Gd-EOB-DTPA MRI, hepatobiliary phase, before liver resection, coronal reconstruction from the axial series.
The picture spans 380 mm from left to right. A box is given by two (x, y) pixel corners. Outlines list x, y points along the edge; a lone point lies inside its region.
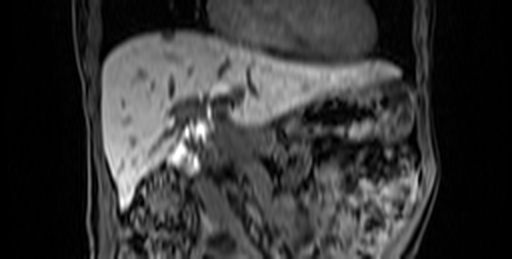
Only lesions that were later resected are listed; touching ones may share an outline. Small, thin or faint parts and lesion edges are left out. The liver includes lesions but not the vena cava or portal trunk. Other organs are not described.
Liver: outline (163, 28) (206, 32) (237, 49) (299, 65) (387, 61) (399, 69) (399, 75) (362, 88) (323, 92) (263, 124) (236, 124) (232, 114) (246, 95) (242, 88) (177, 100) (169, 110) (177, 130) (173, 144) (141, 175) (131, 201) (122, 205) (104, 148) (102, 69) (106, 57) (125, 40). Lesion: (160, 28)-(175, 39), longest diameter 12 mm here, hypointense relative to the liver.